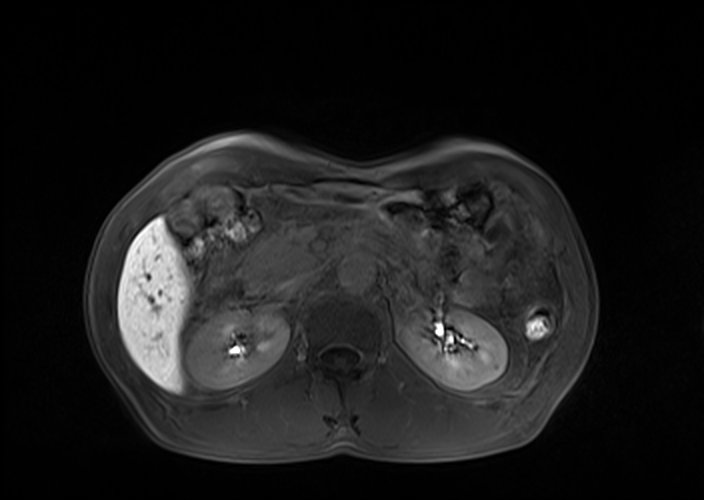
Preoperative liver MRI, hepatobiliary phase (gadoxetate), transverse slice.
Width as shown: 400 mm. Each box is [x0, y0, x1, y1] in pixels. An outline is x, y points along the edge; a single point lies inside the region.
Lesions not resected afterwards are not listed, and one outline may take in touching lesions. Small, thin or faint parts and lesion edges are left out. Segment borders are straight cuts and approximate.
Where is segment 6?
[118, 294, 185, 391].
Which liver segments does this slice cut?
Segments 5 and 6.
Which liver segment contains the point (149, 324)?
Segment 6.
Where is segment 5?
[118, 218, 187, 297].
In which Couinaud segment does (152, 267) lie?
Segment 5.